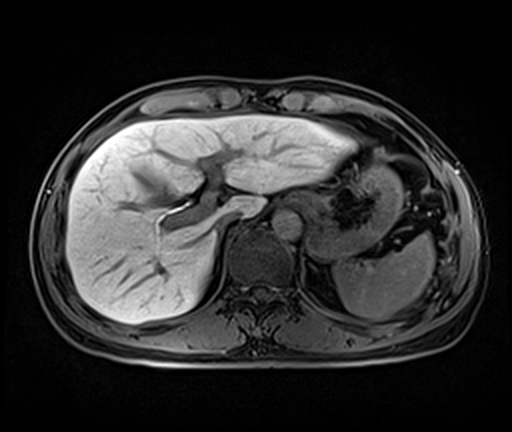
Hepatobiliary-phase MRI of the liver with Gd-EOB-DTPA, axial slice.
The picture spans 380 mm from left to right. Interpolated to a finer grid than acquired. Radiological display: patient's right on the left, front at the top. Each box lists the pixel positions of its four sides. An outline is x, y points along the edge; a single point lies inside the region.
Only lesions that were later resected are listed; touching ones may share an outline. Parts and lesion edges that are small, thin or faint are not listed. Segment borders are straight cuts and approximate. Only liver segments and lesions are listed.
S1 occupies outline (244, 192) (261, 194) (265, 198) (263, 207) (253, 217) (242, 217) (235, 211) (226, 213) (225, 215) (220, 215) (219, 217) (214, 217) (216, 210) (220, 206) (223, 206) (232, 196) (235, 196) (236, 194) (243, 194). S3: outline (254, 114) (301, 118) (319, 124) (347, 138) (351, 147) (315, 181) (288, 185) (269, 193) (244, 191) (226, 179) (224, 166) (228, 154) (225, 151) (202, 155) (188, 120). S4 lies at outline (176, 118) (187, 120) (203, 156) (195, 162) (201, 172) (201, 183) (193, 191) (184, 193) (172, 189) (165, 183) (152, 181) (98, 151) (108, 138) (132, 124). S5 is seen at outline (96, 150) (120, 166) (143, 176) (139, 181) (149, 192) (149, 203) (154, 208) (163, 210) (159, 227) (164, 232) (195, 226) (210, 216) (213, 216) (215, 221) (205, 231) (72, 271) (66, 253) (70, 192) (78, 172). S6 is seen at outline (206, 230) (215, 232) (211, 265) (197, 301) (187, 311) (169, 317) (128, 323) (108, 317) (92, 307) (80, 295) (74, 283) (72, 272).
This slice passes through no resected lesion.